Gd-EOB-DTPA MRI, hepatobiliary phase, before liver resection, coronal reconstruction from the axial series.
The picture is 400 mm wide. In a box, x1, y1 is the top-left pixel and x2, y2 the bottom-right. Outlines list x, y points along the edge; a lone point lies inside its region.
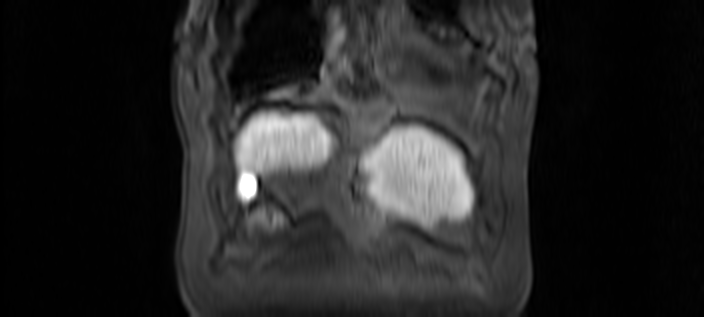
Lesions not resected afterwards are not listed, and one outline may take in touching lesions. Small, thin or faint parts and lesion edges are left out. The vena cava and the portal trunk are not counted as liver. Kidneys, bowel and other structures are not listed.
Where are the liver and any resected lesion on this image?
Liver: outline 257,111 282,111 284,115 287,111 312,111 317,120 323,122 331,138 329,162 312,173 281,173 278,179 261,179 258,173 237,168 238,133 248,117 and outline 406,122 428,127 461,154 463,172 475,196 470,216 440,216 436,226 417,226 414,221 368,209 372,202 364,196 370,188 370,175 358,167 358,159 391,127 404,127.
No lesion that was later resected is cut by this slice.